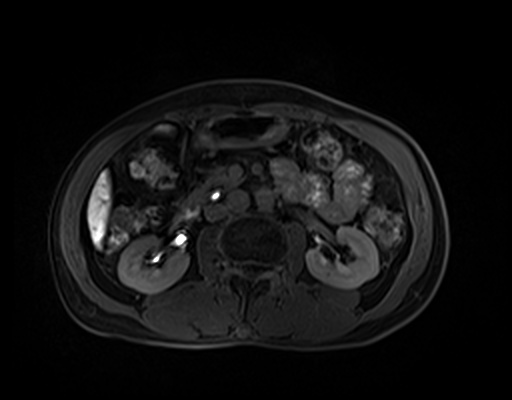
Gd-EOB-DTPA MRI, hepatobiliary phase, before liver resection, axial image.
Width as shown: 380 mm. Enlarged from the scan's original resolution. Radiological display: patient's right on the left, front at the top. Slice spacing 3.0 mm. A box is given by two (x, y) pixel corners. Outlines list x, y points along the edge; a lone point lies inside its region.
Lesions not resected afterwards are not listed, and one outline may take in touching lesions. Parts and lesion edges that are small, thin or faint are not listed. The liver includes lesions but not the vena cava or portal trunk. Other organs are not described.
The liver is seen at outline (104, 172) (109, 184) (109, 195) (107, 196) (105, 217) (103, 218) (103, 233) (99, 241) (94, 241) (90, 222) (88, 221) (88, 204) (90, 203) (92, 190) (100, 174). Right paraspinal musculature: outline (200, 288) (209, 288) (218, 302) (223, 302) (237, 290) (241, 302) (239, 317) (229, 333) (202, 331) (193, 337) (174, 337) (152, 329) (144, 321) (144, 312) (148, 308) (173, 302) (176, 298). The left paraspinal musculature occupies outline (294, 290) (345, 302) (350, 308) (359, 310) (359, 317) (343, 333) (336, 333) (333, 337) (292, 337) (289, 333) (260, 331) (252, 319) (252, 308) (256, 300) (267, 292) (275, 296) (275, 305) (283, 308) (288, 301) (288, 292).
No lesion that was later resected is cut by this slice.